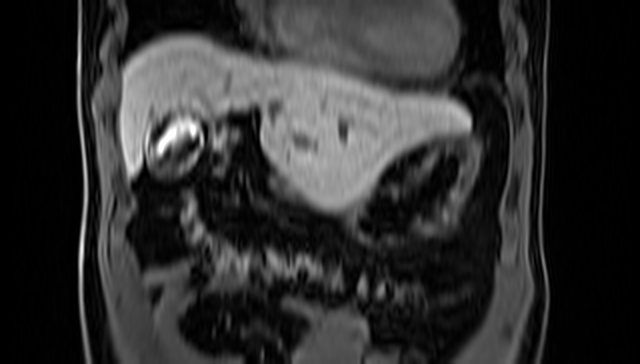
Gadoxetic acid (Gd-EOB-DTPA) enhanced liver MRI, hepatobiliary phase, coronal reformatted image.
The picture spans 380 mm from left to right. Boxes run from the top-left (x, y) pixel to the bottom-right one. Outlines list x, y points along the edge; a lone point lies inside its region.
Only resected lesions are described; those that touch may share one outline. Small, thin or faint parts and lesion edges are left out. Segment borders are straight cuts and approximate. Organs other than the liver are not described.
Segment II is seen at outline 294,66 336,66 339,76 368,76 375,86 384,86 387,91 400,91 403,96 414,96 417,91 442,91 441,101 458,101 465,110 269,111 270,102 278,101 294,84. Segment III lies at outline 265,111 468,111 471,125 463,135 435,135 418,151 387,161 373,183 375,190 350,206 319,206 266,160 258,140. Segment IV: outline 167,35 196,35 221,56 253,66 293,66 293,84 262,116 231,110 224,120 199,120 196,110 157,110 138,171 132,160 138,132 122,122 146,82 128,66 138,66 146,46. Segment V occupies outline 121,126 130,126 132,131 137,132 137,135 133,137 133,150 135,155 131,158 137,168 134,176 129,176 128,173 124,170 126,153 124,150 124,137 120,130. Segment VIII: outline 125,66 127,66 129,71 138,71 139,79 144,81 145,84 139,87 141,94 137,97 135,109 125,112 129,119 123,120 119,126 118,107 122,99 120,94 122,89 120,77.
No lesion that was later resected is cut by this slice.